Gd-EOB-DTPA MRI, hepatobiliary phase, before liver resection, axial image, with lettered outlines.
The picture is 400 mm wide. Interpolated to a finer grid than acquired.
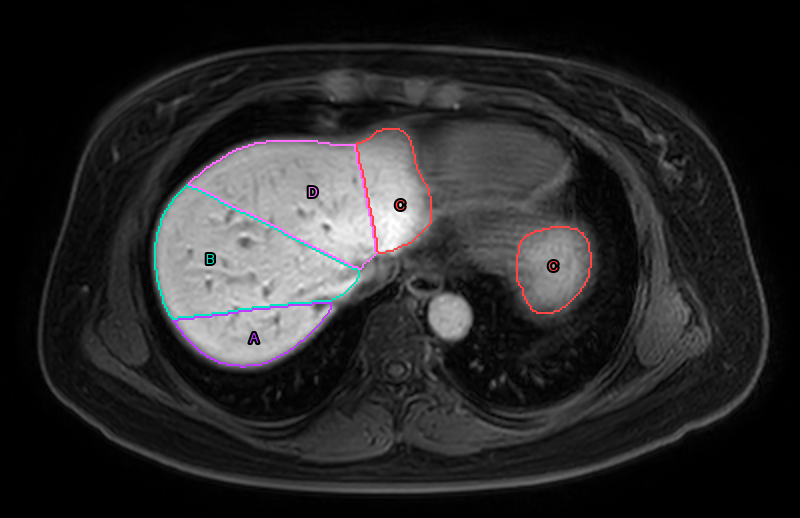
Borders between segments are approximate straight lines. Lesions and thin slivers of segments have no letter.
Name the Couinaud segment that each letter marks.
A: S7
B: S8
C: S2
D: S4